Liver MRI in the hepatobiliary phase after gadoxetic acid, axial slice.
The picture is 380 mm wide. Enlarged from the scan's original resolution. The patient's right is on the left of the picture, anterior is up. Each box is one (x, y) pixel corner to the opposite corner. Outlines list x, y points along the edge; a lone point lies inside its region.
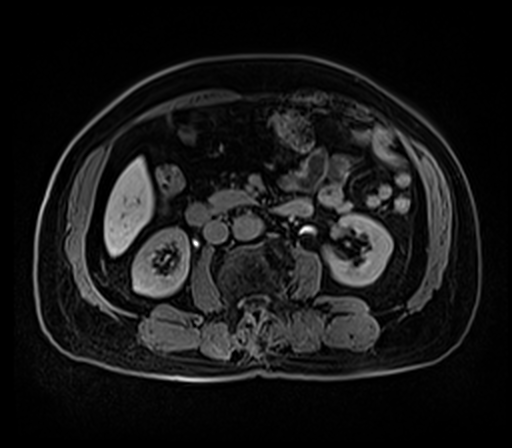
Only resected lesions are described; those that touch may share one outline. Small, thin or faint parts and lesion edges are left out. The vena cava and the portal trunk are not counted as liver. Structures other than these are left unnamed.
The liver is seen at outline 138,158 143,160 151,186 149,219 139,228 129,245 121,253 114,255 108,251 104,237 106,208 118,178. Right back muscle group (paraspinal): outline 142,318 159,318 190,328 204,324 227,324 230,328 247,332 249,337 245,340 245,345 236,347 233,355 229,357 206,357 195,347 181,351 152,351 138,337 138,322. The left back muscle group (paraspinal) occupies outline 298,310 313,310 325,316 328,324 336,316 371,316 379,322 379,333 375,343 361,349 338,349 320,343 309,351 292,351 286,349 285,343 266,343 266,332 278,320.
No lesion that was later resected is cut by this slice.